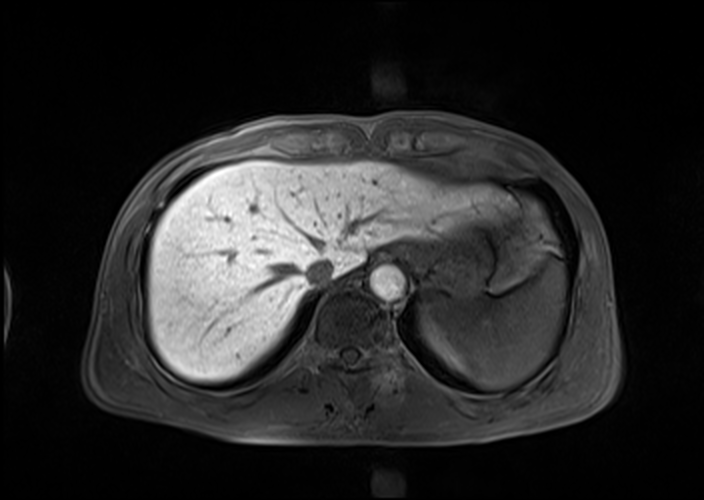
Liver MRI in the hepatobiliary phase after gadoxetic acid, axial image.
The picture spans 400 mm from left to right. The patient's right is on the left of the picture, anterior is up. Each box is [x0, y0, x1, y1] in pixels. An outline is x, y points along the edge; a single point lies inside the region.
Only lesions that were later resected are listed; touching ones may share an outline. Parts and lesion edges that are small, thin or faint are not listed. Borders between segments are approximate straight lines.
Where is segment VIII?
Outline 240,160 245,160 253,170 319,259 303,273 148,259 154,226 170,200 204,172.
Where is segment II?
Outline 348,162 393,162 428,180 450,186 495,184 517,202 517,211 501,219 470,217 437,237 394,239 373,251 346,245 352,221.
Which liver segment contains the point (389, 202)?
Segment II.
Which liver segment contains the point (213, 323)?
Segment VII.
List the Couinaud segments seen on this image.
Segments I, II, IV, VII and VIII.